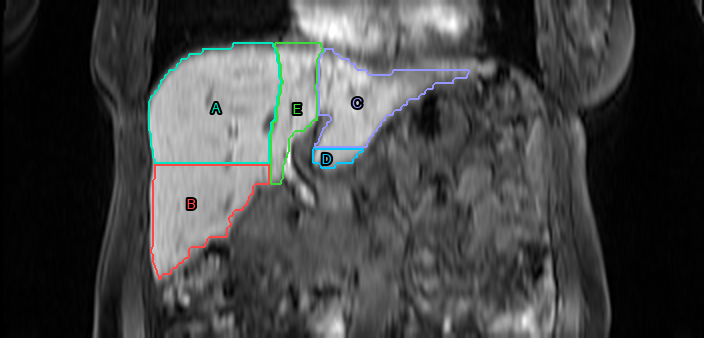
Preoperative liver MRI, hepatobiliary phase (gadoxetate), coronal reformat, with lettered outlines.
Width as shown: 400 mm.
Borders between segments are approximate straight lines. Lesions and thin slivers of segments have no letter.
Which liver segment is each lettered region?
A: Couinaud segment VIII
B: Couinaud segment V
C: Couinaud segment II
D: Couinaud segment III
E: Couinaud segment IV